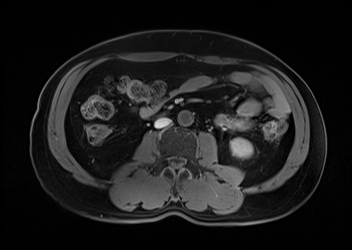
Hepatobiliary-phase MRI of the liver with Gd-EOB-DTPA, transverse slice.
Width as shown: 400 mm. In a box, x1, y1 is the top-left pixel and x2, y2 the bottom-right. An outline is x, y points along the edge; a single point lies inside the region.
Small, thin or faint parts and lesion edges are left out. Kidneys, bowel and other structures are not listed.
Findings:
- Right back muscle group (paraspinal): x1=110 y1=168 x2=168 y2=209
- Left back muscle group (paraspinal): x1=181 y1=173 x2=241 y2=215